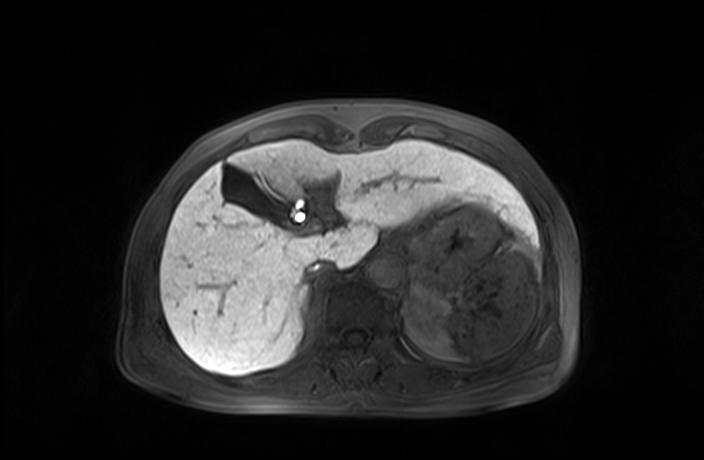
Liver MRI in the hepatobiliary phase after gadoxetic acid, transverse slice.
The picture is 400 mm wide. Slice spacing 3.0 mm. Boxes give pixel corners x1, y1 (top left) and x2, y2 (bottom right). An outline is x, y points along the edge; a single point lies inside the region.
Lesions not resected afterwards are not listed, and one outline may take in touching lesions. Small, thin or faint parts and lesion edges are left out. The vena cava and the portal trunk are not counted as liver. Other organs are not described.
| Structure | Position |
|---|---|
| liver | outline 292,138 330,154 427,140 481,160 523,196 539,247 475,201 434,201 397,225 374,225 375,243 351,267 327,257 305,266 301,335 285,363 208,371 168,325 168,228 218,164 226,202 294,236 347,226 337,175 294,199 232,163 242,150 |
| spleen | x1=450 y1=256 x2=531 y2=357 |